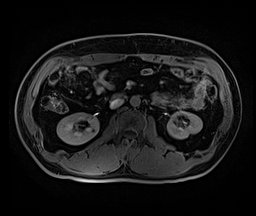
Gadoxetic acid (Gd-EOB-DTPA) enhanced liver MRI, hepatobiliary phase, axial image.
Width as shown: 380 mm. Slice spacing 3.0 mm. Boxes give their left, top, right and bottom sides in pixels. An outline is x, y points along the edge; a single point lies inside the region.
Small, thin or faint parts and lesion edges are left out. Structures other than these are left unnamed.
The right back muscle group (paraspinal) lies at outline (104, 145) (126, 146) (125, 155) (121, 160) (118, 160) (119, 165) (113, 170) (84, 171) (71, 167) (66, 162) (71, 156) (82, 152) (86, 153) (86, 159) (88, 160) (90, 149). The left back muscle group (paraspinal) lies at outline (146, 146) (155, 150) (166, 150) (160, 155) (164, 159) (167, 157) (168, 153) (170, 152) (178, 153) (184, 158) (184, 166) (179, 170) (160, 175) (152, 175) (146, 172) (135, 171) (131, 166) (130, 148) (138, 149).